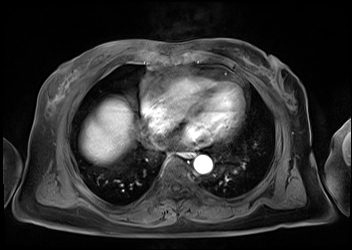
Gd-EOB-DTPA MRI, hepatobiliary phase, before liver resection, transverse slice.
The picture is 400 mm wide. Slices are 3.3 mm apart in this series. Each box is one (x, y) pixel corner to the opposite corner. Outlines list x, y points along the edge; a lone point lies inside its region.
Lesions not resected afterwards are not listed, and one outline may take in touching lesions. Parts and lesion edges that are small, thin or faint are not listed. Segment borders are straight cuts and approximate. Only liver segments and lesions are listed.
Segment 4: (120, 109). Segment 7 lies at (102, 159). Segment 8 is seen at (107, 134).
No lesion that was later resected is cut by this slice.